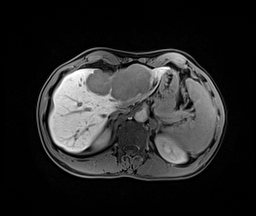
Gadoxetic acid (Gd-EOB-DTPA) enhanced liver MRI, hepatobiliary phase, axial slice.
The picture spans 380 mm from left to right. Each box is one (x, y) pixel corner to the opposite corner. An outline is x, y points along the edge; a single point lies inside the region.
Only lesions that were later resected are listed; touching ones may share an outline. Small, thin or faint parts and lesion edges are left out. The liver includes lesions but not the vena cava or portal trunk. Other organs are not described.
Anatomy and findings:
- Liver: outline 132,64 138,64 151,70 160,67 165,67 166,69 153,85 153,89 149,94 144,95 139,99 119,102 114,109 108,114 100,131 85,148 74,152 58,145 54,141 50,131 49,116 54,108 54,92 63,79 67,75 82,69 97,69 110,75 118,69 126,69
- Spleen: outline 188,78 194,79 203,87 211,99 214,111 214,129 211,141 206,148 200,152 185,151 163,131 164,128 183,129 196,118 197,115 194,108 194,101 185,83
- Lesion: outline 132,64 145,67 150,74 149,88 145,93 138,93 134,97 127,100 119,100 108,92 101,95 89,90 87,78 94,70 101,70 111,76 118,69 125,71; longest diameter 96 mm here; hypointense to the surrounding liver